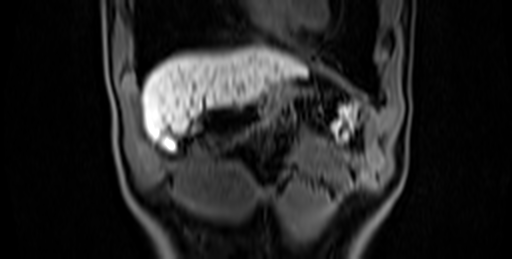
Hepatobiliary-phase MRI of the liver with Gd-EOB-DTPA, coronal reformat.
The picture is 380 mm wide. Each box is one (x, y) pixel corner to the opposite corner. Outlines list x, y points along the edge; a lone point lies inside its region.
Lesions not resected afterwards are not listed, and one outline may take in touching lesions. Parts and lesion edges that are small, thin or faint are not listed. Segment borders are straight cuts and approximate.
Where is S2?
Outline 252,45 263,45 265,49 277,49 279,53 287,53 289,57 293,57 295,61 299,61 301,65 305,65 303,75 222,76 226,67 226,57 228,53 234,53 236,49 250,49.
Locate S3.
Outline 221,77 281,77 281,79 274,84 269,84 256,96 253,96 250,100 245,100 243,104 206,104 208,94.
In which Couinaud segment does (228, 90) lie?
S3.
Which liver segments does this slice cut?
S2, S3 and S4.
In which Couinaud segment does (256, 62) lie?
S2.
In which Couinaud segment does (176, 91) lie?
S4.